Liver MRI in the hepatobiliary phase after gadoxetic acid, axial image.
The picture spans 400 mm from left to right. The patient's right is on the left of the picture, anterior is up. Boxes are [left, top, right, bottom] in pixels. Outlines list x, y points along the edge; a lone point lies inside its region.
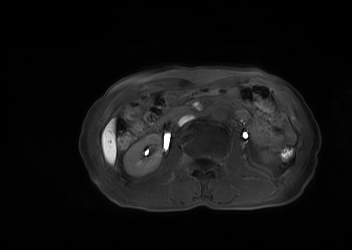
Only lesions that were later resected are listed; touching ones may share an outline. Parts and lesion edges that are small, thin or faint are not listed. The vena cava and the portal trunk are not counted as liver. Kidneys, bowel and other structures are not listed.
The liver lies at outline 114,118 115,158 112,163 108,160 103,148 103,134 108,123. The right back muscle group (paraspinal) lies at (166, 189). Left back muscle group (paraspinal): (244, 191).
No resected lesion lies on this slice.